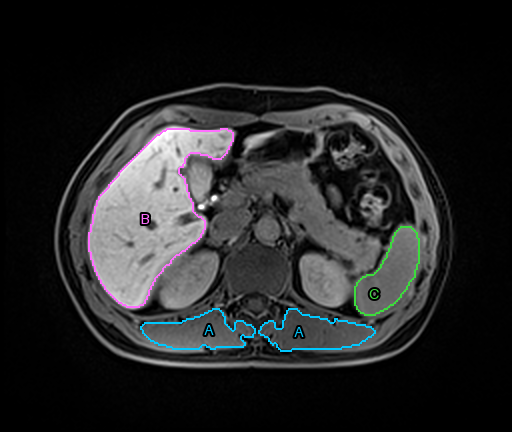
Gd-EOB-DTPA MRI, hepatobiliary phase, before liver resection, transverse slice, with regions outlined and lettered.
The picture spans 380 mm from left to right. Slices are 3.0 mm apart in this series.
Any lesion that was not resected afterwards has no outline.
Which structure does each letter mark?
A: paraspinal muscle group
B: liver
C: spleen